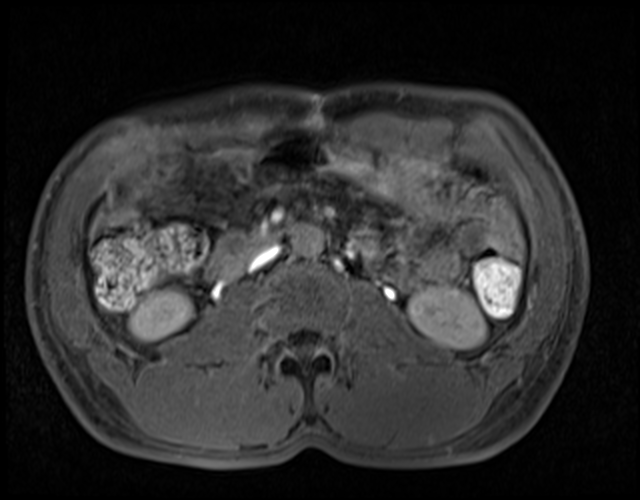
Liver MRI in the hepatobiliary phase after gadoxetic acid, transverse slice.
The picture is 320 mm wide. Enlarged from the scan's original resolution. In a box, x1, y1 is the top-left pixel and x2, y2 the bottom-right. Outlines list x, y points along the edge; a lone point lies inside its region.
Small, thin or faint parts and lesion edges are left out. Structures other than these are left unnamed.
Right paraspinal muscle group: x1=134 y1=364 x2=299 y2=449. Left paraspinal muscle group: x1=314 y1=362 x2=479 y2=445.